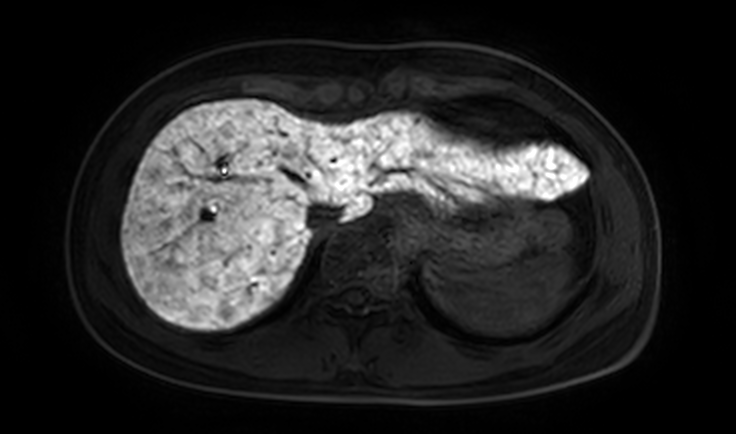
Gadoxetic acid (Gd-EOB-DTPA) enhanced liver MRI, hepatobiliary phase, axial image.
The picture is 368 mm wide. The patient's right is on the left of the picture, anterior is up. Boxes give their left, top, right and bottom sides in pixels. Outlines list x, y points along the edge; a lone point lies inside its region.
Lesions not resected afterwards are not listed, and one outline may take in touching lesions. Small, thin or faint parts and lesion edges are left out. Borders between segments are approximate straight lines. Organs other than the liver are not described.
S1: outline (350, 190) (365, 190) (373, 196) (373, 205) (371, 209) (361, 217) (346, 217) (344, 215) (344, 208) (340, 200) (342, 196) (345, 196). S2 lies at outline (390, 114) (421, 116) (437, 124) (440, 134) (469, 138) (488, 150) (563, 146) (583, 162) (583, 183) (555, 201) (506, 195) (483, 207) (430, 199) (413, 189) (377, 195) (350, 189) (340, 199) (330, 122) (373, 122). S4 occupies outline (234, 100) (263, 100) (296, 116) (329, 122) (339, 199) (334, 201) (298, 175) (222, 113) (218, 104). S7: outline (306, 224) (311, 228) (307, 253) (281, 299) (271, 309) (229, 327) (217, 331) (178, 327) (156, 315) (130, 283) (130, 274). S8 is seen at outline (206, 104) (217, 104) (222, 114) (331, 201) (318, 203) (305, 225) (128, 273) (122, 228) (138, 168) (164, 130) (184, 114). The focal liver lesion is seen at outline (550, 212) (559, 212) (571, 218) (565, 245) (557, 251) (546, 251) (538, 247) (530, 231) (536, 216), measuring 22 mm on this slice, darker than the surrounding parenchyma.